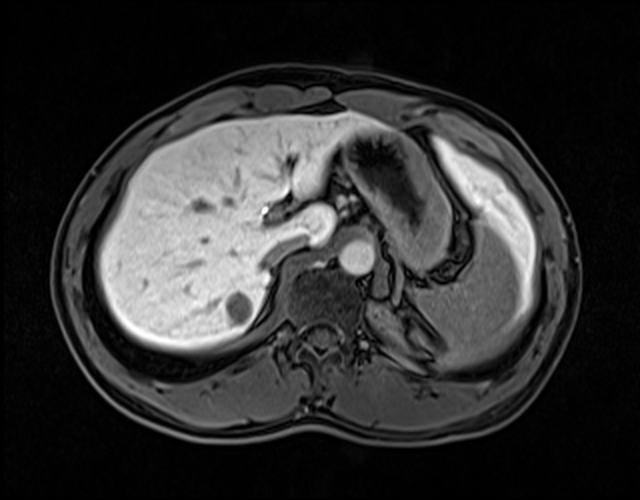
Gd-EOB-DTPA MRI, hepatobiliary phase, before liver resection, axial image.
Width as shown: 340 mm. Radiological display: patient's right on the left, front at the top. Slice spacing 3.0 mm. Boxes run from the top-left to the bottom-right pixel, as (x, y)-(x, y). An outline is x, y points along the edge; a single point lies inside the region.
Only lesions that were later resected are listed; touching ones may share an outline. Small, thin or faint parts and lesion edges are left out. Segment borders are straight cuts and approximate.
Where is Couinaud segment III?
Outline (340, 112) (363, 114) (375, 120) (379, 127) (360, 131) (336, 143) (323, 162) (317, 185) (305, 195) (296, 193) (292, 181) (298, 163) (294, 116) (329, 116) and outline (438, 142) (443, 142) (452, 152) (469, 158) (493, 174) (519, 206) (533, 236) (529, 293) (524, 291) (522, 264) (512, 242) (488, 221) (484, 210) (464, 193) (446, 165).
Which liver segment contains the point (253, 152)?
Couinaud segment IV.
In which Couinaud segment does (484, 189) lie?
Couinaud segment III.
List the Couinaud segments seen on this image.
Couinaud segments I, III, IV, VII and VIII.
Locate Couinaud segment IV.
Outline (268, 116) (293, 116) (295, 155) (285, 160) (289, 189) (283, 197) (268, 203) (260, 217) (198, 135) (198, 130) (228, 120).
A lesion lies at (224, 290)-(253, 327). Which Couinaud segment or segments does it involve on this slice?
Couinaud segment VII.
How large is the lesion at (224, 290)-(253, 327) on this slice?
About 21 mm.